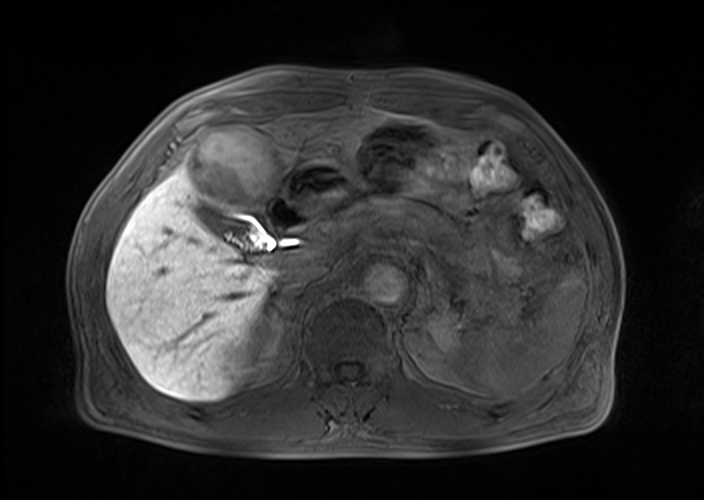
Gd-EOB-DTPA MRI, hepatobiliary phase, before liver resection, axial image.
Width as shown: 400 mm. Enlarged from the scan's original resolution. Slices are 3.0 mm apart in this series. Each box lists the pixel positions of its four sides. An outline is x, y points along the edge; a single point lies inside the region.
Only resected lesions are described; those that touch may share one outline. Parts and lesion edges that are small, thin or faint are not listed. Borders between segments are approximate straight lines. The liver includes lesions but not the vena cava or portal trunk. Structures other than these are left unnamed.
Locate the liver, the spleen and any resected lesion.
The liver occupies outline (224, 126) (267, 136) (281, 158) (283, 179) (261, 207) (224, 209) (196, 195) (191, 209) (206, 232) (233, 250) (236, 264) (265, 272) (269, 285) (237, 348) (237, 377) (231, 389) (217, 399) (182, 399) (156, 389) (134, 365) (110, 317) (106, 282) (118, 240) (138, 204) (182, 169) (196, 140) (208, 130). The spleen lies at outline (570, 282) (583, 284) (583, 309) (567, 355) (513, 393) (482, 381) (470, 365) (472, 348) (517, 340) (538, 321) (552, 294). The hepatic lesion lies at outline (218, 128) (255, 130) (275, 144) (283, 166) (283, 179) (271, 199) (261, 207) (232, 205) (206, 197) (194, 189) (188, 175) (190, 156) (198, 142), lying in segment 4, measuring 55 mm on this slice, darker than the surrounding parenchyma.